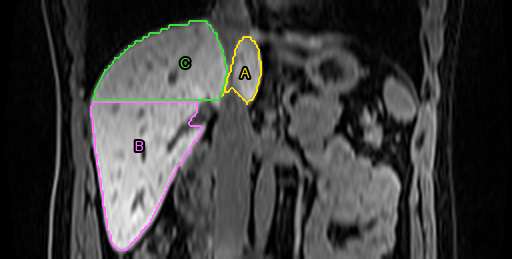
Gadoxetic acid (Gd-EOB-DTPA) enhanced liver MRI, hepatobiliary phase, coronal reformatted image, with regions outlined and lettered.
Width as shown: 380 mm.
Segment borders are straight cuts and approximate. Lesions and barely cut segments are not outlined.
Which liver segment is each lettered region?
A: segment I
B: segment V
C: segment VIII